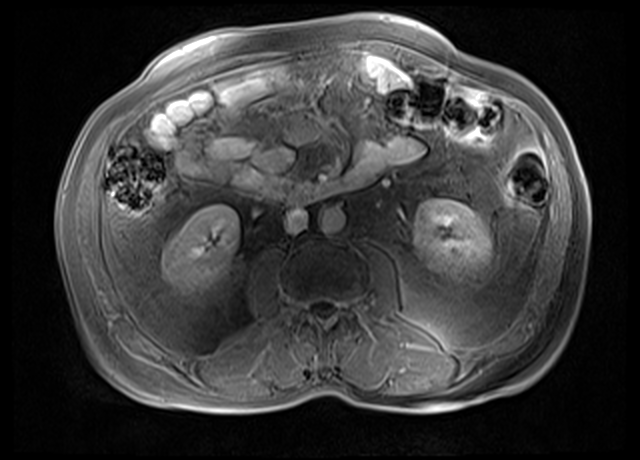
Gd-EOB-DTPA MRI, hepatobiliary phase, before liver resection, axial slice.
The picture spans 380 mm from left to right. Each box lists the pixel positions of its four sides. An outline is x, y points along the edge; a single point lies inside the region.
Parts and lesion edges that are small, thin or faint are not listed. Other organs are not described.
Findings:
- Right paraspinal muscle group (erector spinae): left=192, top=330, right=313, bottom=397
- Left paraspinal muscle group (erector spinae): left=332, top=326, right=455, bottom=391